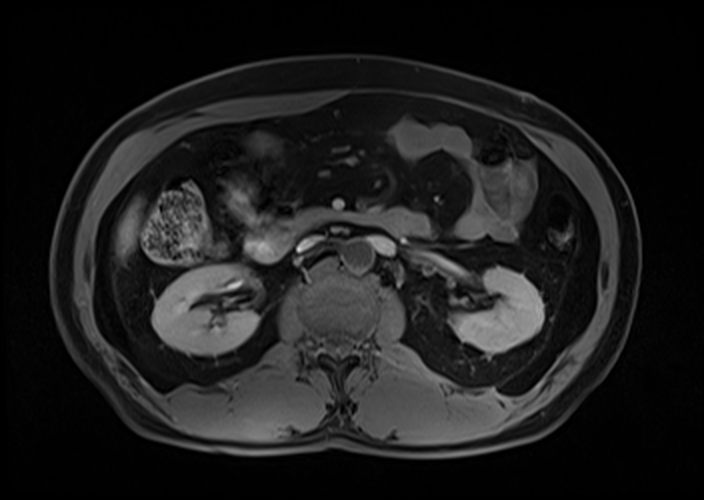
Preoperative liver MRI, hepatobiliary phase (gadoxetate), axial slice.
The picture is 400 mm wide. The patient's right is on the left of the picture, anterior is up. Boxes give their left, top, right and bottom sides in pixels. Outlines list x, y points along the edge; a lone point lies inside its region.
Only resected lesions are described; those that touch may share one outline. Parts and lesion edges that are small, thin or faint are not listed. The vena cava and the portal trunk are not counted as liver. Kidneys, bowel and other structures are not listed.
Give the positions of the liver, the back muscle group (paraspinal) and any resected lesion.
The liver is seen at left=116, top=198, right=141, bottom=253. The right back muscle group (paraspinal) is seen at left=172, top=370, right=331, bottom=437. The left back muscle group (paraspinal) lies at left=346, top=368, right=503, bottom=439.
No lesion that was later resected is cut by this slice.